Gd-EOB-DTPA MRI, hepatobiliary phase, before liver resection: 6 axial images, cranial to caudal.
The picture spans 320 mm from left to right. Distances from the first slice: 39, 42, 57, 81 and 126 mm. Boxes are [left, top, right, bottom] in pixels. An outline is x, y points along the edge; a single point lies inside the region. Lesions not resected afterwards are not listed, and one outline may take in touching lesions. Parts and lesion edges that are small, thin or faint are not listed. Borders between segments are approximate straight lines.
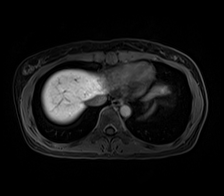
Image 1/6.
Shows segments II, IV, VII and VIII.
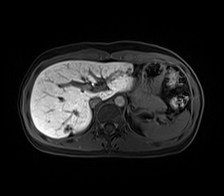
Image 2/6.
Shows segments I, III, IV, VII and VIII. Hepatic lesion at [63, 124, 73, 133], lying in segment VII, longest diameter 16 mm here, hypointense relative to the liver.
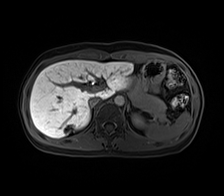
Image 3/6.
Shows segments I, III, IV, V and VI. Hepatic lesion at [63, 124, 75, 134], in segment VI, longest diameter 22 mm here, hypointense relative to the liver.
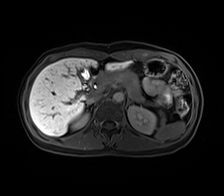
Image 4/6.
Shows segments III, IV, V and VI.
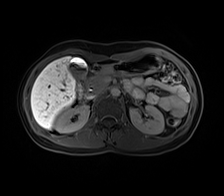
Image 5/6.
Shows segments V and VI.
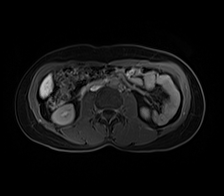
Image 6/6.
Shows the liver.
Overall: hepatic lesion in segment VI, extending into segment VII, up to 22 mm across; later resected.